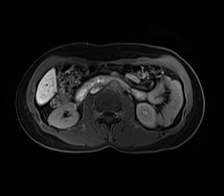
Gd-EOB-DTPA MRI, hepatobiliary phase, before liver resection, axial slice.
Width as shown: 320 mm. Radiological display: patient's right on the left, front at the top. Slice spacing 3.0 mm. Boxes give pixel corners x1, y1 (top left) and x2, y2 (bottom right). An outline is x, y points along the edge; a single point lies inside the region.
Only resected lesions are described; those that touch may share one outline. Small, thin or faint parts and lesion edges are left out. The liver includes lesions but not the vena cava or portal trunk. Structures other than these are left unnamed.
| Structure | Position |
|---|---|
| liver | outline 51,69 54,70 55,90 45,102 39,103 36,97 38,86 42,78 |
| right back muscle group (paraspinal) | outline 85,124 92,124 93,128 97,132 99,130 99,126 102,126 106,130 106,137 104,138 104,141 98,145 81,145 68,141 60,134 61,130 63,131 68,129 75,129 83,126 |
| left back muscle group (paraspinal) | outline 121,122 125,127 130,123 135,127 138,126 146,131 157,133 157,135 145,143 136,143 128,145 120,144 115,140 113,130 114,127 |